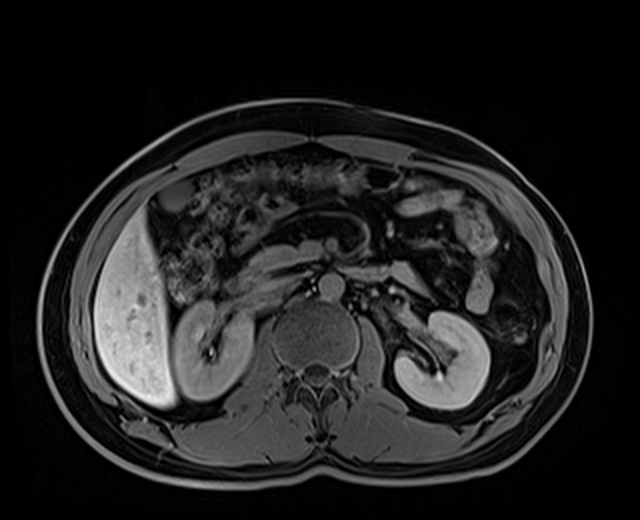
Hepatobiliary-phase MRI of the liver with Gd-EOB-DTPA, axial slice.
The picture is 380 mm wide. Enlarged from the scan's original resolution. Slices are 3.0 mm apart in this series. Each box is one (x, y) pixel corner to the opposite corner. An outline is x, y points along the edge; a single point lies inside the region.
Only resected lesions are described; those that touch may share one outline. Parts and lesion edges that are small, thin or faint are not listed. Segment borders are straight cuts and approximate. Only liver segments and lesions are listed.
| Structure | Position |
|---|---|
| S5 | outline 138,210 145,218 145,235 161,284 165,315 94,323 96,290 102,268 124,226 |
| S6 | outline 156,316 165,316 167,367 173,384 173,401 167,405 148,403 122,387 106,369 96,343 94,324 |
No lesion that was later resected is cut by this slice.